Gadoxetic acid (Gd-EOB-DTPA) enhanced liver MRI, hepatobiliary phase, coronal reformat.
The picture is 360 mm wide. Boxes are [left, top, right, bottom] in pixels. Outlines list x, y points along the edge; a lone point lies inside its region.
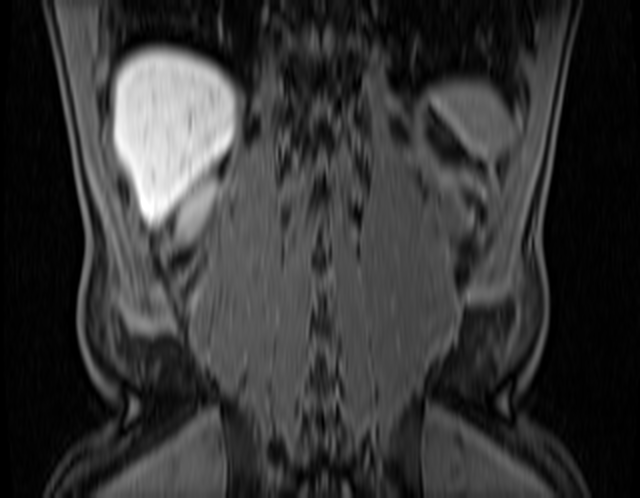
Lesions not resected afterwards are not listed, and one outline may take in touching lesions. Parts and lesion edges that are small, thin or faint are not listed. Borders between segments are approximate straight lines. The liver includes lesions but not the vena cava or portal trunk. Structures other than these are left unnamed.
Liver: outline 137,50 186,50 189,56 204,56 239,88 235,101 239,110 231,126 235,135 229,147 218,161 205,163 195,175 191,191 177,200 160,229 147,229 142,222 134,188 126,185 128,175 120,172 110,141 114,104 110,82 126,57. The spleen lies at outline 453,87 480,87 491,100 499,101 495,110 503,113 503,129 495,138 493,154 488,161 481,161 462,141 460,132 453,130 442,113 430,104 431,100 438,100 441,93 450,93.